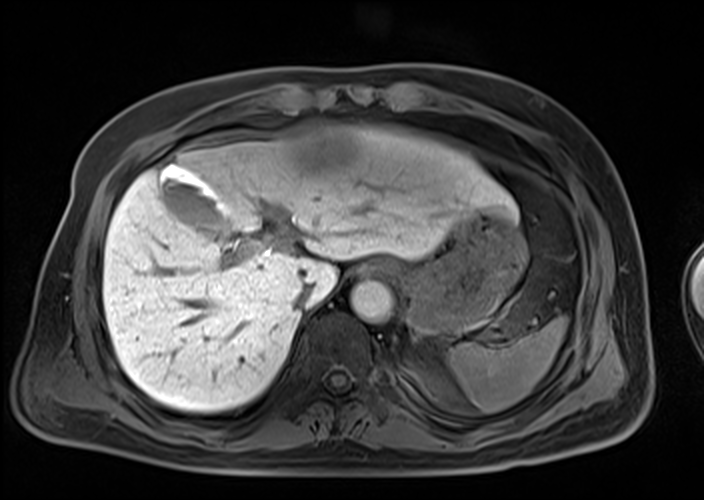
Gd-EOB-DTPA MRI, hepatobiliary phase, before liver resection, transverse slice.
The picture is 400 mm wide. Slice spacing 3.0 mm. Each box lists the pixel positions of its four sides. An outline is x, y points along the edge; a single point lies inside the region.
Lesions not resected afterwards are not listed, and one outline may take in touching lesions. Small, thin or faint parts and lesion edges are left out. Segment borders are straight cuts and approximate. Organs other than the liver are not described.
Segment 1 is seen at outline (298, 256) (329, 262) (337, 270) (335, 285) (319, 303) (314, 303) (313, 307) (306, 307) (306, 300) (310, 297) (314, 284) (304, 283) (303, 289) (298, 291) (294, 287) (294, 276) (288, 267). Segment 2: outline (316, 124) (377, 126) (459, 150) (511, 196) (519, 208) (519, 225) (503, 217) (478, 217) (446, 233) (419, 261) (391, 253) (351, 261) (318, 257) (304, 249) (300, 230) (280, 207) (260, 143) (285, 140). Segment 4 is seen at outline (240, 142) (261, 144) (279, 202) (279, 207) (268, 203) (261, 210) (267, 233) (278, 244) (303, 252) (287, 267) (248, 243) (230, 217) (228, 206) (232, 204) (203, 173) (174, 161) (184, 152) (215, 150). Segment 7 occupies outline (290, 306) (295, 306) (295, 311) (299, 312) (299, 323) (279, 373) (255, 399) (252, 397) (239, 407) (228, 407) (223, 411) (188, 411) (146, 395) (120, 367) (112, 351) (114, 346) (106, 323) (106, 320) (118, 318). Segment 8 occupies outline (134, 180) (151, 190) (166, 212) (195, 226) (202, 234) (223, 234) (242, 244) (255, 246) (262, 254) (285, 264) (293, 276) (293, 287) (299, 292) (295, 305) (106, 319) (102, 309) (106, 240) (114, 212). The hepatic lesion lies at outline (334, 132) (347, 132) (359, 144) (359, 151) (345, 169) (333, 175) (322, 175) (302, 171) (288, 159) (288, 152) (300, 140), lying in segment 2, 42 mm across on this slice, hypointense to the surrounding liver.